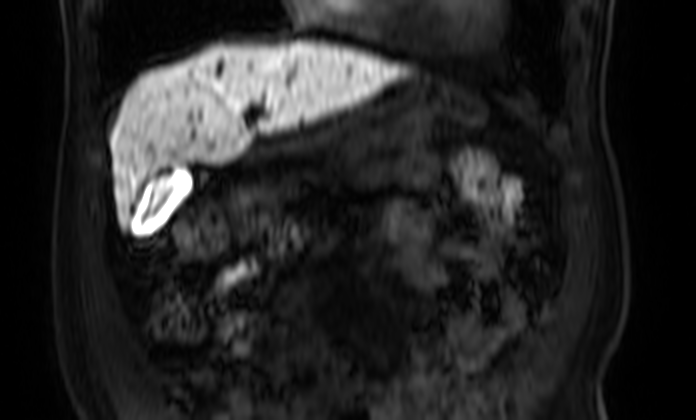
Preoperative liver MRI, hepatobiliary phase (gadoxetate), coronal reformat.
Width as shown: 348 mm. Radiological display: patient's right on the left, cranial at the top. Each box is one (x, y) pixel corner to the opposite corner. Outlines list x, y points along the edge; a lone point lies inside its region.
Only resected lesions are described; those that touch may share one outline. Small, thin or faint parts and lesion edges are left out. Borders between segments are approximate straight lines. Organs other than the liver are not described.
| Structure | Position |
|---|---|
| S2 | outline 260,40 272,40 275,44 314,44 322,40 345,48 370,48 371,56 410,64 415,74 395,79 390,87 369,95 368,103 351,107 346,115 270,115 254,102 258,94 256,45 |
| S3 | outline 255,116 319,116 319,122 298,131 259,131 |
| S4 | outline 226,40 259,40 255,45 255,107 247,107 243,117 245,130 253,133 251,150 237,155 234,163 208,163 208,81 228,46 |
| S5 | outline 114,148 207,148 207,163 179,163 176,167 153,167 147,171 137,189 141,194 133,197 137,206 127,217 131,229 128,234 116,218 118,205 112,182 116,161 110,158 |
| S8 | outline 211,40 225,40 227,46 207,81 207,147 113,147 106,142 110,129 122,118 118,109 124,106 124,97 132,90 130,85 143,72 150,72 159,64 178,64 193,52 208,48 |
| focal liver lesion | (112, 160) to (137, 203); in S5; measuring 22 mm on this slice |